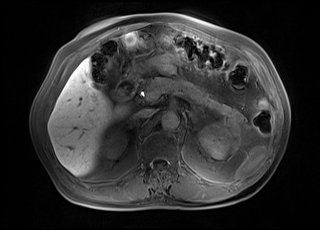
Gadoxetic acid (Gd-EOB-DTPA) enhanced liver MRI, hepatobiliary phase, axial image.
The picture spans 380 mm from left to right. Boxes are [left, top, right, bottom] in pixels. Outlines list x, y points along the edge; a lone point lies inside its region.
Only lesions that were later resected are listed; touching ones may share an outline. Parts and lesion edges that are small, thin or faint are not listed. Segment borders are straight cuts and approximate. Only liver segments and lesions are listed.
S5: (79, 99). S6 lies at (75, 140).